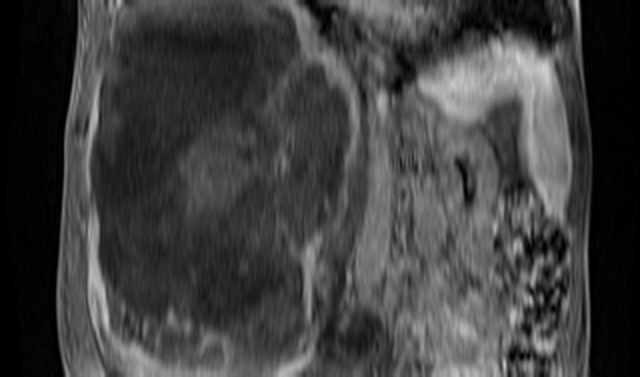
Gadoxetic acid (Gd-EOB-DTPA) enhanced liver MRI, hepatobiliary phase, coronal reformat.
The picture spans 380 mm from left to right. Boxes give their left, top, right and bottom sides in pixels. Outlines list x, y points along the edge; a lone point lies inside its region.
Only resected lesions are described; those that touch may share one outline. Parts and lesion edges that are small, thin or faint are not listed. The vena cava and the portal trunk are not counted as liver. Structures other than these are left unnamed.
{"liver": "outline (114, 0) (297, 0) (317, 25) (325, 63) (353, 89) (361, 116) (359, 145) (347, 154) (353, 192) (341, 222) (349, 228) (317, 248) (319, 281) (307, 290) (313, 328) (297, 363) (279, 366) (283, 376) (128, 376) (132, 366) (98, 340) (86, 287) (84, 148) and outline (501, 41) (540, 41) (545, 57) (555, 60) (553, 75) (559, 78) (571, 136) (571, 187) (557, 228) (558, 219) (548, 216) (550, 207) (536, 192) (544, 178) (530, 163) (532, 148) (522, 145) (524, 95) (509, 87) (491, 101) (495, 110) (490, 117) (447, 117) (442, 101) (421, 93) (418, 86) (425, 65) (464, 59)", "focal liver lesion": "box left=88, top=0, right=353, bottom=376; measuring 245 mm on this slice; hypointense relative to the liver"}